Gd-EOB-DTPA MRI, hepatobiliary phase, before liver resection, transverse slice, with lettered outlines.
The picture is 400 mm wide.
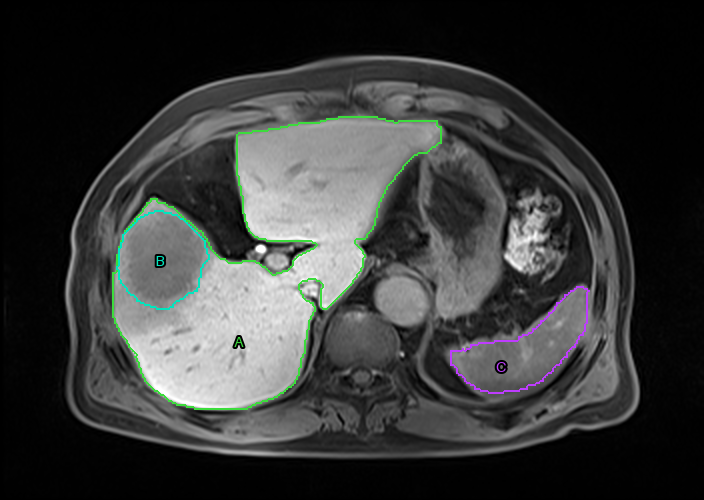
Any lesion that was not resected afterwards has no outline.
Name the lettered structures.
A: liver
B: liver lesion (later resected)
C: spleen